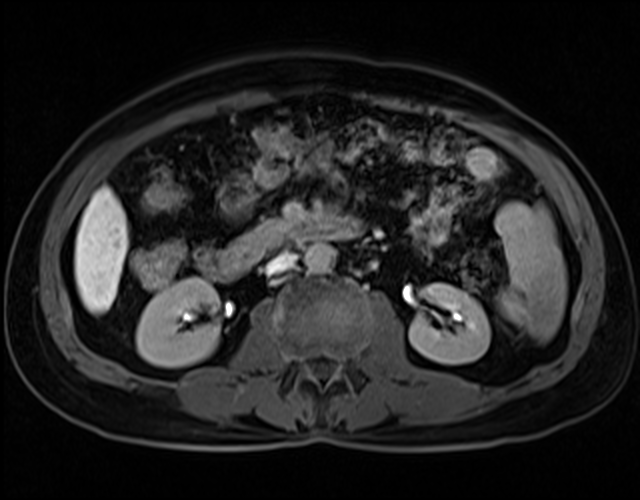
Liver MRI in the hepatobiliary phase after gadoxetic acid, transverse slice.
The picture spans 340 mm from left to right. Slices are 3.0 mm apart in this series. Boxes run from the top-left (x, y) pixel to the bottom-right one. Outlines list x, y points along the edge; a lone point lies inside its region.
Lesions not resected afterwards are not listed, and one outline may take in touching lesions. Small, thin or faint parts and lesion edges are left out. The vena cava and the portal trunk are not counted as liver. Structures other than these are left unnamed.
{"liver": "outline 102,188 113,194 125,216 127,245 115,295 109,307 94,311 84,303 80,293 76,244 82,218 94,194", "spleen": "outline 538,206 543,206 551,218 565,272 565,301 559,325 543,339 532,331 532,294 544,255 544,234 536,215", "right paraspinal muscle group": "outline 250,376 269,378 277,388 278,402 290,392 305,394 315,408 315,419 306,425 296,417 295,427 286,429 262,419 253,409 229,417 202,417 178,395 186,380 209,378 233,390", "left paraspinal muscle group": "outline 374,382 410,390 434,384 461,384 477,392 477,401 465,411 435,421 404,421 403,413 386,413 379,423 356,427 353,431 348,431 345,417 337,425 328,423 330,400 359,396"}
No resected lesion lies on this slice.